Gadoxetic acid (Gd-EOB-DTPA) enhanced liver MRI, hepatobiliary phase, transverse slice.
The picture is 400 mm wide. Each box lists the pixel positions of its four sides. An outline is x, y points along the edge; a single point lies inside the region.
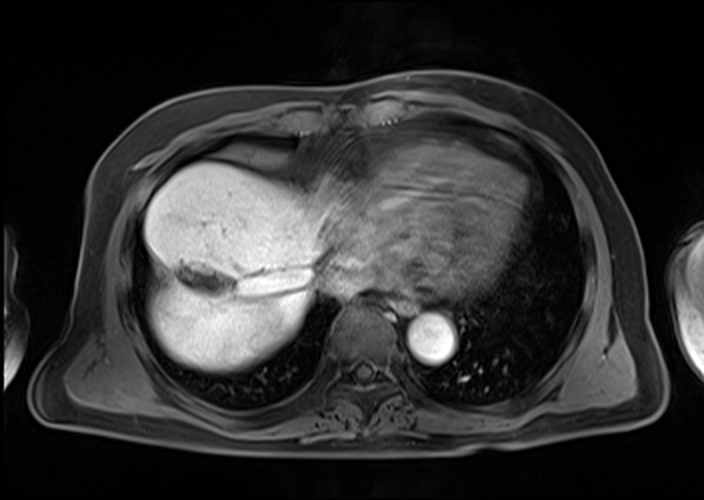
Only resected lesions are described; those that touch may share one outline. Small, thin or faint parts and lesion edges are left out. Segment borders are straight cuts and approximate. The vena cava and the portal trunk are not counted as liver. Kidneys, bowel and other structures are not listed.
{"liver": "left=146, top=164, right=313, bottom=367"}
This slice passes through no resected lesion.